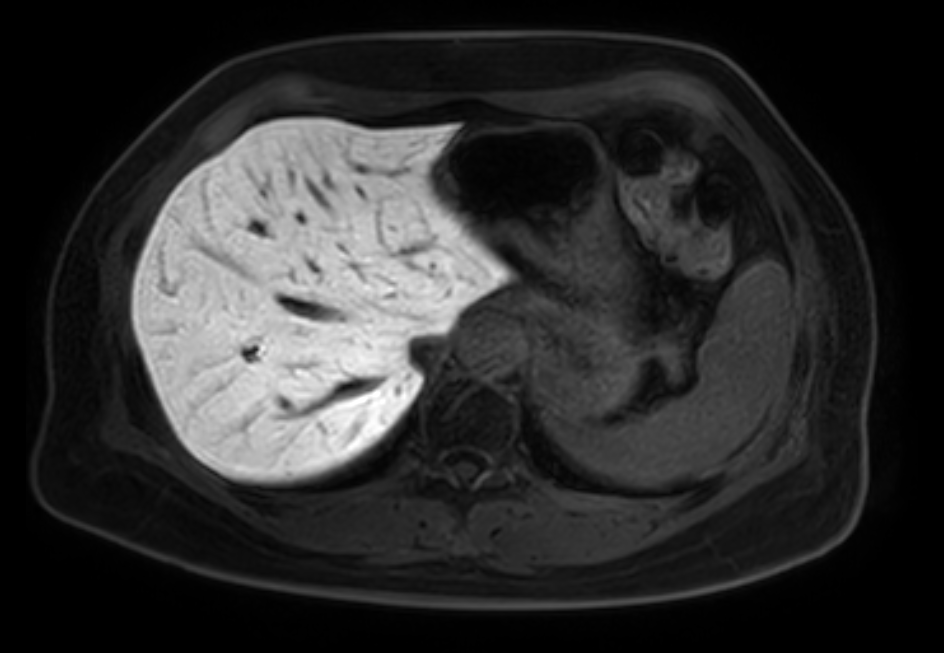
Liver MRI in the hepatobiliary phase after gadoxetic acid, axial slice.
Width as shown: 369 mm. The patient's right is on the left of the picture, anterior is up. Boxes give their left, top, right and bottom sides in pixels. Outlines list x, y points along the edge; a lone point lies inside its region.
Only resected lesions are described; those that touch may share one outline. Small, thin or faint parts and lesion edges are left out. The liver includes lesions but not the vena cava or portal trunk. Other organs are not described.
{"liver": "left=132, top=119, right=513, bottom=477", "spleen": "outline (768, 263) (782, 271) (787, 286) (783, 359) (752, 425) (723, 455) (673, 479) (627, 483) (599, 473) (551, 435) (556, 424) (571, 430) (624, 430) (686, 399) (699, 386) (702, 348) (710, 343) (733, 282) (745, 271)"}
This slice passes through no resected lesion.